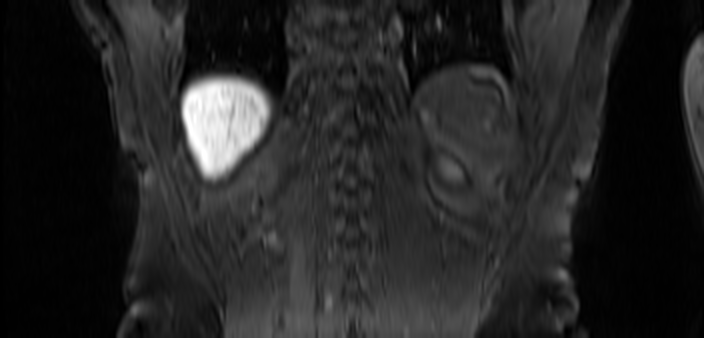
Gadoxetic acid (Gd-EOB-DTPA) enhanced liver MRI, hepatobiliary phase, coronal reconstruction from the axial series.
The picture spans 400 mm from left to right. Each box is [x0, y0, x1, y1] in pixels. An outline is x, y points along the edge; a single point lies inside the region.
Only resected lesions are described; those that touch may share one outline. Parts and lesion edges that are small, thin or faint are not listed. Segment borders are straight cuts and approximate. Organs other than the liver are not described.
{"S6": "(216, 148)", "S7": "(214, 102)"}
No lesion that was later resected is cut by this slice.